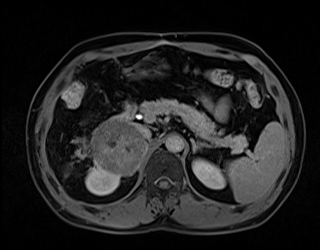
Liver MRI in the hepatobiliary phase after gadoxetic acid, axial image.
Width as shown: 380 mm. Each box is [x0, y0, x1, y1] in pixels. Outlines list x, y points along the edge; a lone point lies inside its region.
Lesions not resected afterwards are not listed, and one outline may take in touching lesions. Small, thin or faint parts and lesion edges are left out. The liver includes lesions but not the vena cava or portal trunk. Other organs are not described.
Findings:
- Spleen: outline 274,123 279,125 283,136 281,165 265,191 258,195 255,199 249,201 239,201 236,199 233,187 231,186 229,167 231,164 237,162 238,160 251,157 264,129 268,125
- Right back muscle group (paraspinal): outline 140,194 145,196 146,205 151,202 153,197 156,197 160,202 159,212 156,213 152,217 153,220 149,222 142,223 139,221 134,226 114,225 94,215 97,212 107,212 121,207
- Left back muscle group (paraspinal): outline 184,194 190,195 199,202 208,202 222,211 238,213 238,216 222,226 187,226 171,217 175,209 169,211 170,207 166,204 170,196 175,196 178,199
- Hepatic lesion: outline 122,116 126,117 132,125 136,126 146,143 145,153 142,156 137,167 128,175 107,172 96,164 92,155 92,133 95,129 106,122 111,117 118,118; longest diameter 73 mm here